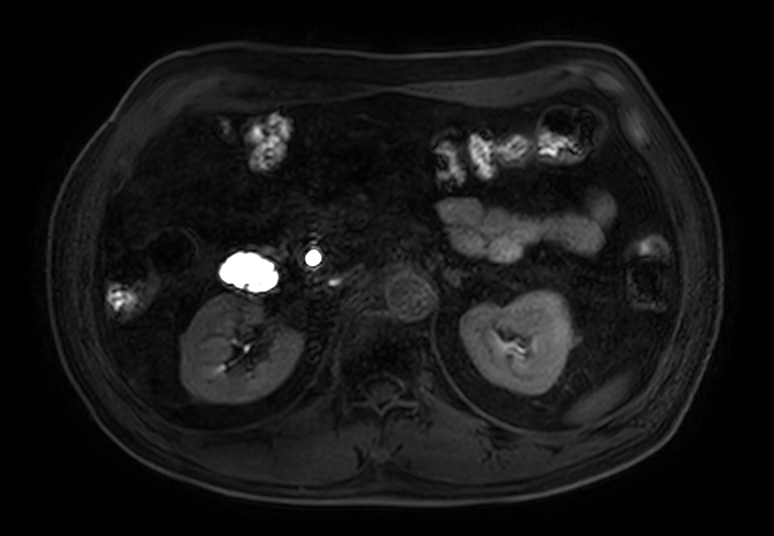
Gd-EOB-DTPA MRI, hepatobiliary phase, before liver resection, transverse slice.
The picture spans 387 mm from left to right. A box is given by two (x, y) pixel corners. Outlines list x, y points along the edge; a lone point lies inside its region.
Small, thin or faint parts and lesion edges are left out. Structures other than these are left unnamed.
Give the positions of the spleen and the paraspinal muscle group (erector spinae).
Spleen: outline (622, 372) (627, 372) (631, 376) (631, 385) (607, 413) (593, 419) (584, 419) (579, 423) (574, 423) (570, 419) (570, 410) (577, 406) (584, 396) (593, 394) (594, 390) (599, 390) (602, 384) (611, 382). The right paraspinal muscle group (erector spinae) lies at outline (318, 398) (333, 398) (337, 404) (338, 432) (352, 424) (373, 426) (373, 441) (365, 453) (357, 454) (353, 473) (317, 481) (290, 481) (238, 473) (208, 461) (208, 450) (253, 444). The left paraspinal muscle group (erector spinae) is seen at outline (422, 392) (491, 424) (483, 437) (494, 450) (513, 450) (527, 442) (553, 454) (551, 461) (527, 473) (489, 477) (424, 473) (415, 463) (400, 461) (388, 430) (400, 420) (424, 423).